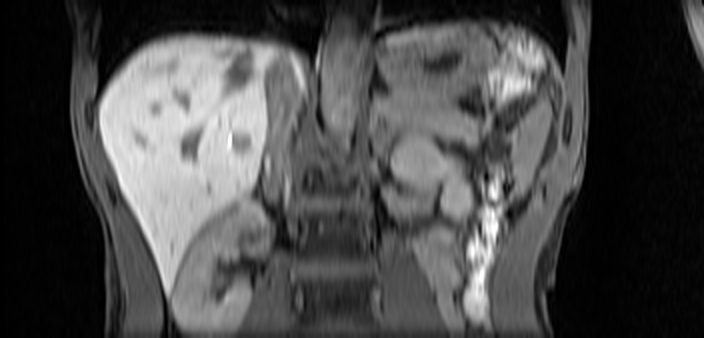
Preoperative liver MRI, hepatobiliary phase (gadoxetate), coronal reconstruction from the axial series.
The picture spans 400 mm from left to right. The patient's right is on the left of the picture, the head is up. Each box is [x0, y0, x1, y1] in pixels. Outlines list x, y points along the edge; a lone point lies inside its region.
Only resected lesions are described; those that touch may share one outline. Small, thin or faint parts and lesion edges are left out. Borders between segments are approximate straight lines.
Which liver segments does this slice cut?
Couinaud segments V, VII and VIII.
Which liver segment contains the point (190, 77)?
Couinaud segment VIII.
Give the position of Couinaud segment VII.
Outline 243,42 254,42 257,48 269,48 271,61 265,75 265,89 257,89 255,84 249,84 244,77 246,59 242,56.